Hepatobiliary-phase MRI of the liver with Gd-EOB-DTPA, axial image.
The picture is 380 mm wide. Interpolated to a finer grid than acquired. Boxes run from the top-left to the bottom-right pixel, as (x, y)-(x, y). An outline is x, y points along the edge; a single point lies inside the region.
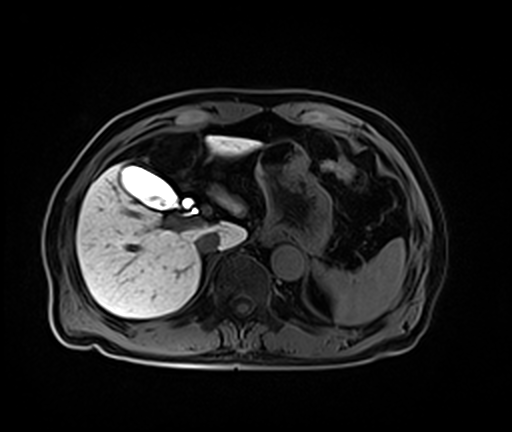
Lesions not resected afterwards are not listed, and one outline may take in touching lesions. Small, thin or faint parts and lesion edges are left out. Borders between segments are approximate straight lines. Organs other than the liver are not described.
S1 lies at outline (224, 220) (241, 226) (247, 232) (247, 235) (241, 243) (227, 249) (220, 249) (218, 247) (220, 240) (215, 233) (200, 235) (198, 230). S3 lies at (208, 136)-(259, 155). S5 occupies outline (110, 168) (117, 168) (115, 185) (134, 204) (139, 204) (159, 216) (157, 227) (160, 230) (178, 234) (186, 230) (197, 230) (199, 235) (193, 245) (78, 247) (76, 234) (84, 198) (90, 186). S6 is seen at (78, 246)-(199, 317).